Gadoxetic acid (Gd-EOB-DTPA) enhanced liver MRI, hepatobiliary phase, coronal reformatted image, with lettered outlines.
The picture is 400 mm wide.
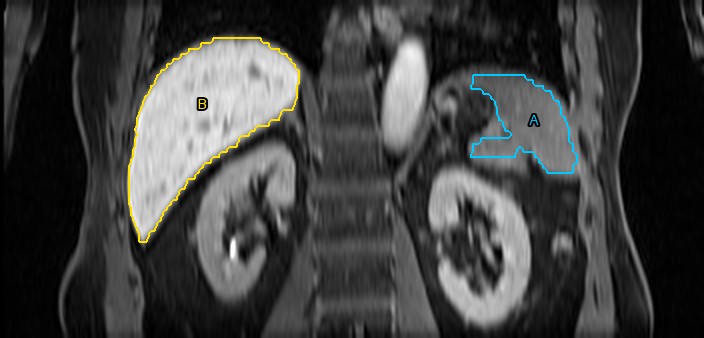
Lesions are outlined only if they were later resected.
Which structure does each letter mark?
A: spleen
B: liver